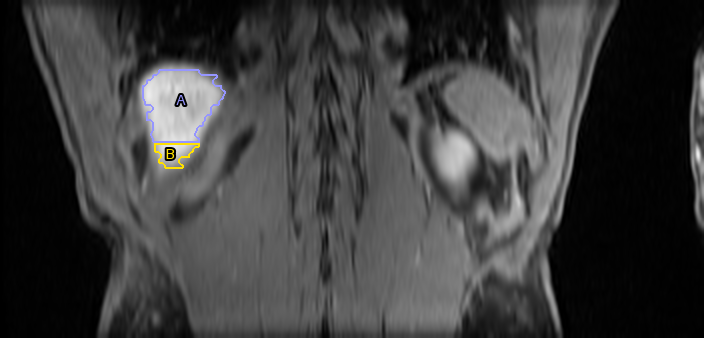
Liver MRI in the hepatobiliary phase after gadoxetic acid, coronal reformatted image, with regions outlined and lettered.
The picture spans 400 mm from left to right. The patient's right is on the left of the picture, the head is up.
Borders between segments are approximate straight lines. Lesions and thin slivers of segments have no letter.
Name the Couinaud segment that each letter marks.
A: segment VII
B: segment VI